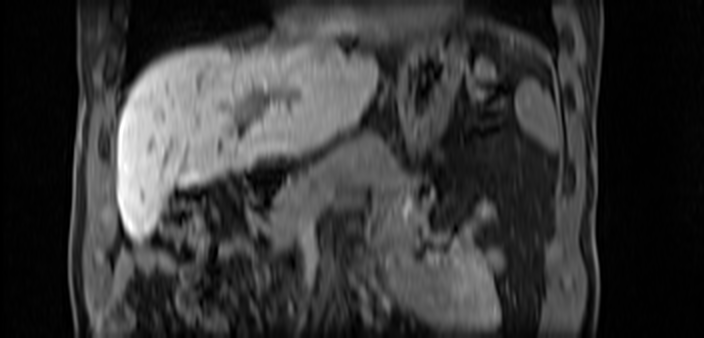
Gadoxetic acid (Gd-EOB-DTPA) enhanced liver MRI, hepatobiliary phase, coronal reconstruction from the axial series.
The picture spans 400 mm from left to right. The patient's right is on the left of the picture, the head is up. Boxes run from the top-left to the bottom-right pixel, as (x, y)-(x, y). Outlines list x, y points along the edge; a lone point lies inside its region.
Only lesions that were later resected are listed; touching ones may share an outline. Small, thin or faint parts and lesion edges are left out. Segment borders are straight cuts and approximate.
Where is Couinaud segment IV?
Outline (256, 48) (287, 48) (291, 67) (276, 89) (255, 83) (237, 107) (233, 125) (247, 138) (255, 162) (219, 173) (210, 184) (189, 184) (198, 149) (182, 141) (184, 107) (170, 91) (179, 79) (194, 79) (211, 53) (254, 53).
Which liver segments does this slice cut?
Couinaud segments II, III, IV, V and VIII.
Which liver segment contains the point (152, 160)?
Couinaud segment V.